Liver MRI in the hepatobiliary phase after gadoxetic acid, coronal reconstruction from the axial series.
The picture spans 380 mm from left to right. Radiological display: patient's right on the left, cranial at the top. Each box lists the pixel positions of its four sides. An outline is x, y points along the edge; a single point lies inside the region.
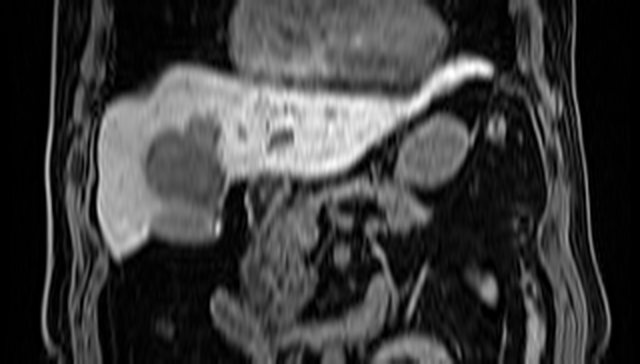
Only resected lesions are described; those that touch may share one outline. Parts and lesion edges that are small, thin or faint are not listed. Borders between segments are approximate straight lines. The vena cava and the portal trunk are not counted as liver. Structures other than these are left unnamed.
Liver: outline (447, 61) (490, 61) (493, 69) (490, 75) (469, 75) (462, 85) (435, 95) (397, 130) (387, 130) (379, 145) (342, 176) (231, 181) (214, 211) (157, 211) (147, 241) (122, 262) (114, 261) (108, 238) (102, 236) (96, 200) (98, 122) (113, 96) (146, 91) (167, 66) (210, 66) (231, 81) (406, 96) (422, 91) (430, 72). The lesion lies at left=144, top=111, right=227, bottom=211, in S5 and S8, 64 mm across on this slice, darker than the surrounding parenchyma.